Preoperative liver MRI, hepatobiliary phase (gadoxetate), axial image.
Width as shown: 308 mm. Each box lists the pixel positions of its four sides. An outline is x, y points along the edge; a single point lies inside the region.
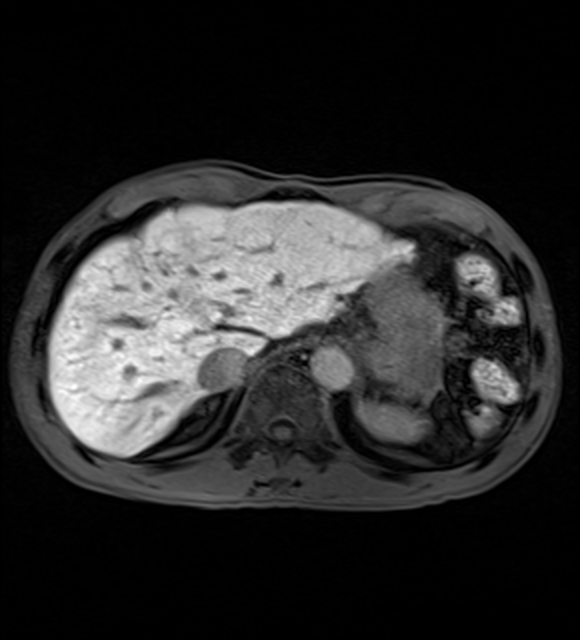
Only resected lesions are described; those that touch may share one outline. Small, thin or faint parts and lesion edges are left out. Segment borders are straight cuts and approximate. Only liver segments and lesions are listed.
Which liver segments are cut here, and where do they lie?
Segment 1 occupies outline (218, 328) (241, 328) (250, 332) (257, 332) (265, 336) (265, 343) (253, 355) (248, 355) (235, 347) (220, 347) (210, 351) (204, 338) (212, 330). Segment 2 is seen at outline (258, 202) (307, 202) (339, 208) (375, 226) (384, 236) (409, 244) (411, 249) (352, 289) (329, 319) (306, 321) (293, 331) (275, 337) (232, 327) (220, 319) (162, 214) (190, 206) (235, 210). Segment 4 lies at outline (158, 216) (165, 220) (221, 320) (203, 339) (68, 295) (78, 270) (94, 252) (114, 240) (137, 238). Segment 7 lies at outline (190, 378) (197, 380) (201, 395) (177, 416) (159, 439) (131, 455) (116, 455) (86, 445) (66, 425) (52, 397). Segment 8 is seen at outline (66, 296) (201, 338) (209, 353) (199, 364) (197, 375) (189, 379) (52, 395) (50, 336).
No lesion that was later resected is cut by this slice.